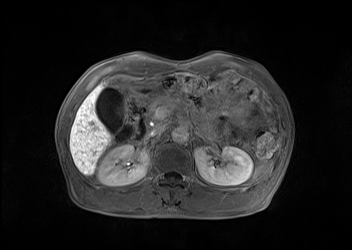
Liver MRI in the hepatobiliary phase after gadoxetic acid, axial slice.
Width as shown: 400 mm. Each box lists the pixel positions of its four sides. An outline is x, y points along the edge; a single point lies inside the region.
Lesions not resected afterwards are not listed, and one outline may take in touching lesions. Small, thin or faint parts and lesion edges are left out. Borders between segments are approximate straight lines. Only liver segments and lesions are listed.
Findings:
- Segment V (right anterior section, inferior): left=70, top=88, right=110, bottom=154
- Segment VI (right posterior section, inferior): outline (108, 145) (106, 148) (104, 149) (104, 150) (100, 154) (99, 157) (97, 159) (93, 173) (91, 174) (82, 173) (82, 172) (75, 164) (72, 155) (85, 152) (93, 149) (96, 149) (100, 147) (107, 146)
This slice passes through no resected lesion.